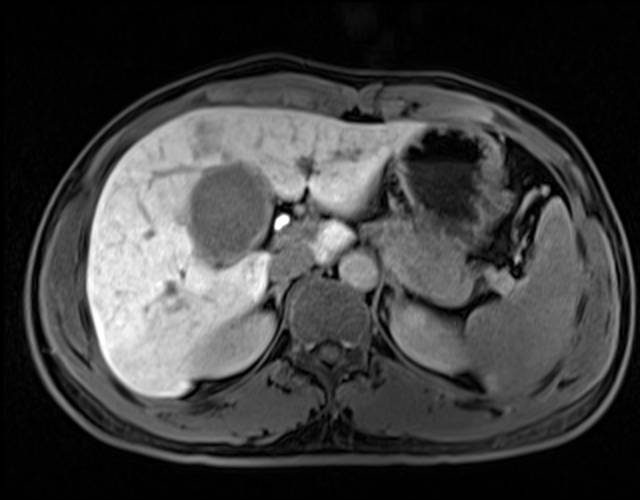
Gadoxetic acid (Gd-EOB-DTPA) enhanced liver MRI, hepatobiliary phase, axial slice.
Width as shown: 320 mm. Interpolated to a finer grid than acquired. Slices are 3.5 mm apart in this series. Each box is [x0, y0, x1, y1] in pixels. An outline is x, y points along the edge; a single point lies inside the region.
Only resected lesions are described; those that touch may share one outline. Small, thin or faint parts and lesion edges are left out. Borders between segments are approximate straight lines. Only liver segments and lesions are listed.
Anatomy and findings:
- Segment 1: outline 330,220 341,222 351,232 351,239 327,259 318,259 312,244 324,224
- Segment 3: outline 322,116 350,124 417,122 421,131 381,162 355,207 340,211 316,199 308,185 316,173 314,148
- Segment 4: outline 206,108 277,108 321,116 313,157 301,160 301,171 307,180 303,191 297,197 286,197 272,187 270,195 190,113
- Segment 5: outline 186,114 191,114 273,196 271,225 255,248 256,252 267,254 265,277 88,285 92,222 110,174 134,144
- Segment 6: outline 238,278 265,278 265,287 255,303 226,319 203,340 191,360 187,387 181,393 146,395 128,387 114,373 100,347 88,286
- Lesion: outline 222,152 229,152 232,162 257,166 269,178 273,217 265,237 251,253 229,269 214,271 192,257 186,228 172,219 172,210 184,209 200,172 219,162 and outline 200,120 225,120 225,127 219,132 217,140 221,146 219,151 213,157 200,157 197,161 192,161 190,142 194,137 194,128; located in segment 5; longest diameter 60 mm here (largest piece); hypointense relative to the liver